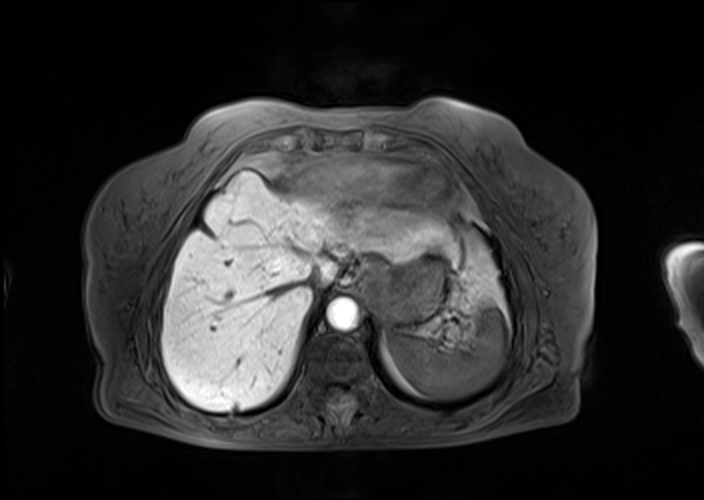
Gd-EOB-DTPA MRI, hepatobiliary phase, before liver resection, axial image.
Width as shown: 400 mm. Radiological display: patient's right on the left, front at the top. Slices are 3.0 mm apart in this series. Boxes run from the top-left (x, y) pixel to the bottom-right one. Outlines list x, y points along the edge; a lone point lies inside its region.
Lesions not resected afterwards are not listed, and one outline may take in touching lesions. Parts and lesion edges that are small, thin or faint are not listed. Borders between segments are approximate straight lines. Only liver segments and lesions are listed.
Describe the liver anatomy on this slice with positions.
Segment 1 is seen at (316, 256) to (337, 281). Segment 2: (322, 206) to (459, 267). Segment 4 lies at outline 244,170 257,174 264,186 277,192 284,200 321,202 323,229 327,230 329,253 314,257 292,243 287,235 280,233 263,219 258,219 245,205 232,199 224,186. Segment 7 is seen at outline 304,282 313,292 313,301 303,316 295,361 287,379 265,403 245,409 206,409 178,391 164,361 164,330. Segment 8 is seen at outline 218,192 311,254 315,267 303,283 164,329 164,302 174,256 198,228 214,237 204,223 204,212.
No resected lesion lies on this slice.